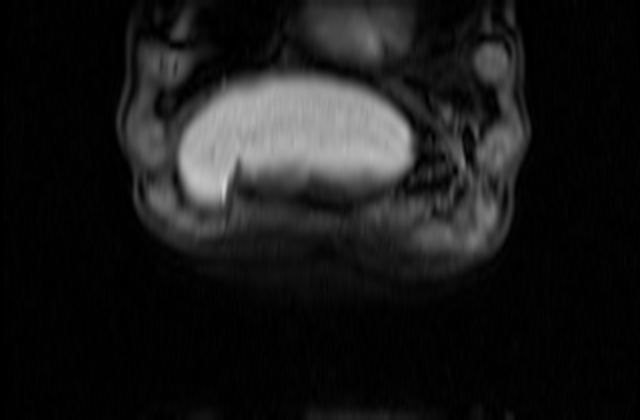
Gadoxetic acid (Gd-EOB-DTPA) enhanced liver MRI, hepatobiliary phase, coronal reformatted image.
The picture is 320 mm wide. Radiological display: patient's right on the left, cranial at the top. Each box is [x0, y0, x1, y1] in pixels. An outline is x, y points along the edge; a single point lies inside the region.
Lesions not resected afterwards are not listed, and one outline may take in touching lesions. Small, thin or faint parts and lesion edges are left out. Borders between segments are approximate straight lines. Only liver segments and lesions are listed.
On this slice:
- Segment II: [258, 77, 395, 111]
- Segment III: [240, 111, 415, 188]
- Segment IV: outline 241,84 263,85 241,159 227,176 218,202 197,202 180,166 184,134 205,105 212,105 223,91 238,91
This slice passes through no resected lesion.